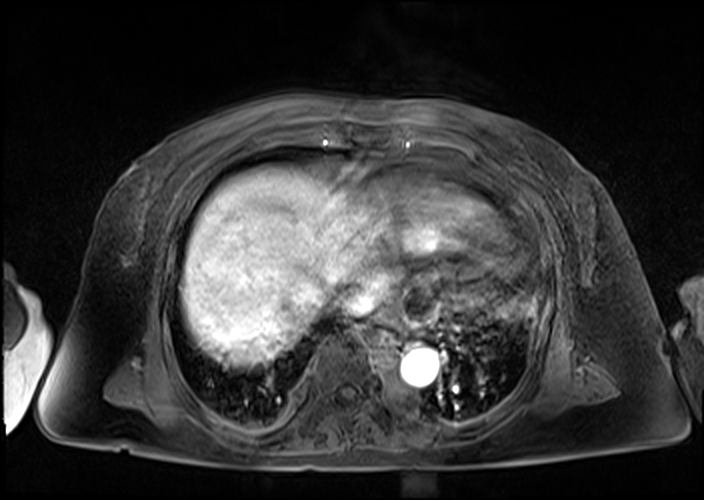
Gadoxetic acid (Gd-EOB-DTPA) enhanced liver MRI, hepatobiliary phase, transverse slice.
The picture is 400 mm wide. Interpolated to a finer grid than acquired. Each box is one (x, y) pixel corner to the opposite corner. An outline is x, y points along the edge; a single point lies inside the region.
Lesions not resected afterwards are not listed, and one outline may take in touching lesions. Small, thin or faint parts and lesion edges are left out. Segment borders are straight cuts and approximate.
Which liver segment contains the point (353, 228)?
Segment II.
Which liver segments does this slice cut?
Segments II, IV, VII and VIII.